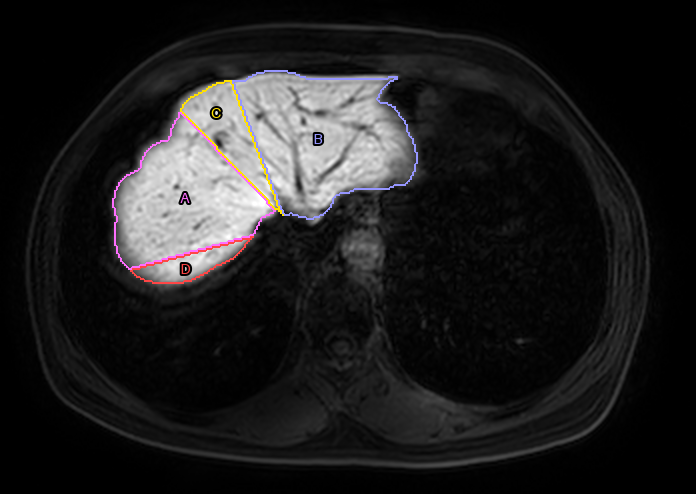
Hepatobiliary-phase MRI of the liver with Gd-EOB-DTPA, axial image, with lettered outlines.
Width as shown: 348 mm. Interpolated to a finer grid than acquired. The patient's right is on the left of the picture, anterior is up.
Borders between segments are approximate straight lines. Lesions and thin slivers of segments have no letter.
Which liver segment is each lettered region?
A: segment VIII
B: segment II
C: segment IV
D: segment VII